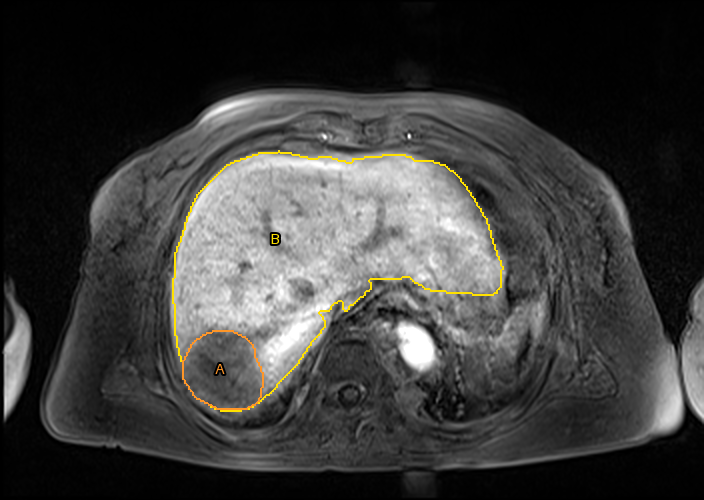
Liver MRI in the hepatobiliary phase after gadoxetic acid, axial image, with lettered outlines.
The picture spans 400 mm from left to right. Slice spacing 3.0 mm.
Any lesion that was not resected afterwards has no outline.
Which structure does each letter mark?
A: hepatic lesion (later resected)
B: liver